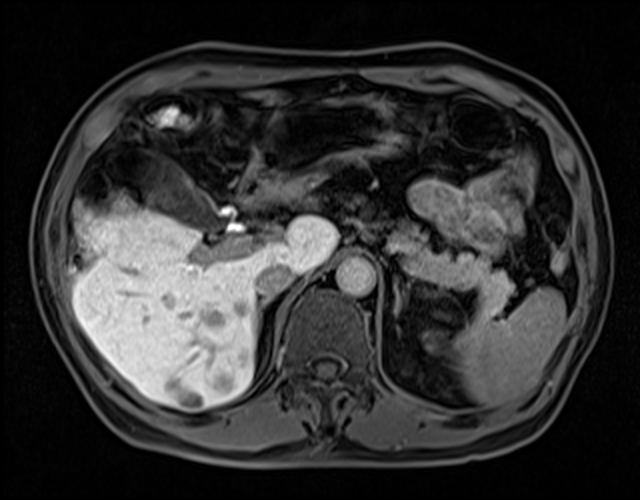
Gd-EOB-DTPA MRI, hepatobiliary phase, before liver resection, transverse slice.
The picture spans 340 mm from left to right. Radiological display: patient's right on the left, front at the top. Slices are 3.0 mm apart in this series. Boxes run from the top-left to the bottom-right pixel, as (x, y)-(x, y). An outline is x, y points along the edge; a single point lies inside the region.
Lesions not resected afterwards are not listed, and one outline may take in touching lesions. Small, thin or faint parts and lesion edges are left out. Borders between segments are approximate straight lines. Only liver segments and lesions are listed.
Segment 1 is seen at outline (298, 216) (331, 220) (339, 228) (339, 243) (331, 257) (303, 273) (294, 273) (285, 267) (258, 271) (254, 256) (268, 244) (285, 242) (284, 234). Segment 5 lies at outline (78, 198) (98, 214) (163, 214) (199, 226) (205, 235) (187, 256) (194, 268) (203, 270) (214, 262) (253, 256) (257, 271) (76, 281) (96, 261) (90, 246) (72, 231) (72, 204). Segment 6 is seen at outline (246, 272) (263, 272) (255, 280) (255, 377) (243, 395) (207, 411) (182, 411) (144, 395) (100, 355) (90, 336) (80, 327) (72, 307) (74, 282). Liver lesion 1 is seen at outline (164, 292) (171, 292) (175, 296) (175, 307) (171, 311) (168, 311) (166, 306) (160, 301) (160, 296), in segment 6, 11 mm across on this slice, hypointense to the surrounding liver. Liver lesion 2: outline (170, 378) (177, 378) (186, 388) (197, 390) (203, 396) (203, 405) (197, 409) (184, 409) (177, 401) (168, 397) (164, 391) (164, 384), located in segment 6, measuring 24 mm on this slice, hypointense relative to the liver. Liver lesion 3: outline (212, 308) (219, 308) (219, 311) (225, 316) (225, 323) (219, 329) (208, 329) (204, 325) (206, 316), located in segment 6, longest diameter 13 mm here, hypointense to the surrounding liver. Liver lesion 4: outline (216, 372) (227, 372) (235, 380) (235, 387) (233, 388) (233, 391) (230, 391) (227, 395) (224, 395) (221, 391) (212, 391) (210, 389) (210, 384) (212, 383) (212, 376), in segment 6, longest diameter 14 mm here, hypointense to the surrounding liver. Liver lesion 5 lies at outline (238, 300) (245, 300) (249, 304) (247, 317) (238, 317) (234, 313) (234, 304), lying in segment 6, measuring 10 mm on this slice, darker than the surrounding parenchyma.